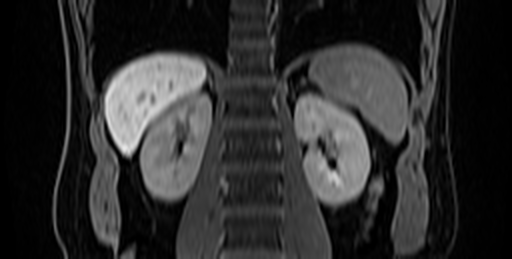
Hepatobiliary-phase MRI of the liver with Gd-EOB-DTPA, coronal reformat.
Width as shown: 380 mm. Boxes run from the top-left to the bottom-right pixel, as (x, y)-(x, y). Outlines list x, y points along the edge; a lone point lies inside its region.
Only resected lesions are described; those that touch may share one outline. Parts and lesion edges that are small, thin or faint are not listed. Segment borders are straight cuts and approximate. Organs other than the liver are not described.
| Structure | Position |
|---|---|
| segment VI | outline (107, 93) (185, 93) (185, 95) (177, 96) (157, 116) (153, 116) (147, 122) (135, 148) (130, 153) (123, 153) (120, 146) (116, 144) (106, 120) |
| segment VII | (108, 53)-(205, 92) |
This slice passes through no resected lesion.